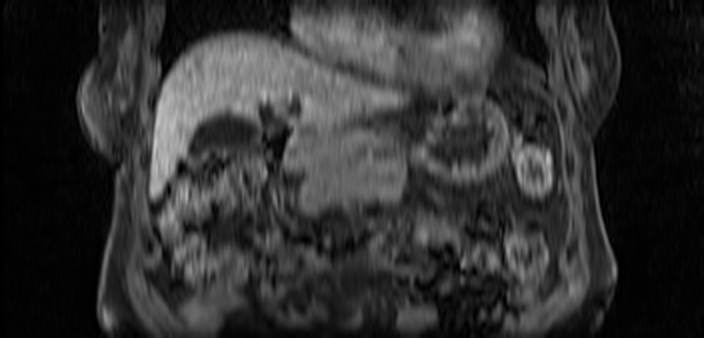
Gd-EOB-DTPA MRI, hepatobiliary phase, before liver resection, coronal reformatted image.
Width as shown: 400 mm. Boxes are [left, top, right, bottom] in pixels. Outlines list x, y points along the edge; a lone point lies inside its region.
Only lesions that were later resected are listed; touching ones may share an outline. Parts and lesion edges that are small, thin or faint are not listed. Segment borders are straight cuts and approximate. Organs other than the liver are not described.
Located structures:
- Segment II: outline 309,74 322,74 325,79 354,79 363,90 390,95 397,104 392,110 301,110
- Segment III: outline 302,111 381,111 381,114 355,115 348,126 333,126 330,136 313,136 310,126 307,130 301,126 297,131 288,125 289,121 301,121
- Segment IV: outline 215,37 254,37 257,42 272,42 275,48 285,48 309,70 301,104 294,110 259,110 255,120 246,120 244,115 207,115 203,121 202,117 216,104 216,96 212,93 218,72
- Segment V: outline 156,116 200,116 203,125 189,133 189,141 185,143 185,157 181,157 175,165 173,178 167,180 161,194 151,200 150,149 154,146
- Segment VIII: outline 203,42 217,43 217,72 211,91 215,104 202,116 156,115 162,85 178,67 180,59 187,53 194,53